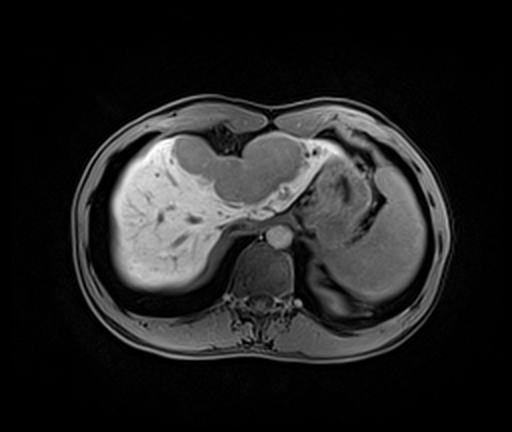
Preoperative liver MRI, hepatobiliary phase (gadoxetate), axial image.
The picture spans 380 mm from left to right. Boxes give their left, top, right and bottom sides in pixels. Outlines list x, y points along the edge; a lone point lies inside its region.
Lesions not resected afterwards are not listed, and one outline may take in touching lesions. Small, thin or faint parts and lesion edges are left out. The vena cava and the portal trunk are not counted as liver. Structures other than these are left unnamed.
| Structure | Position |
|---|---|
| liver | left=112, top=132, right=337, bottom=287 |
| spleen | outline (382, 166) (393, 166) (403, 174) (417, 202) (425, 224) (425, 255) (415, 273) (399, 289) (379, 299) (358, 299) (349, 289) (336, 283) (324, 262) (328, 254) (349, 250) (372, 225) (380, 206) (388, 199) (374, 183) (374, 174) |
| hepatic lesion | left=174, top=134, right=303, bottom=203; measuring 97 mm on this slice; darker than the surrounding parenchyma |